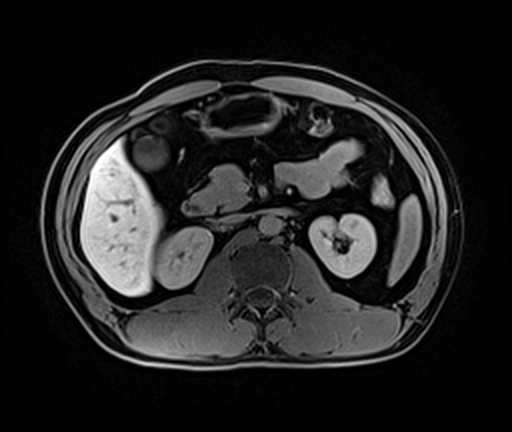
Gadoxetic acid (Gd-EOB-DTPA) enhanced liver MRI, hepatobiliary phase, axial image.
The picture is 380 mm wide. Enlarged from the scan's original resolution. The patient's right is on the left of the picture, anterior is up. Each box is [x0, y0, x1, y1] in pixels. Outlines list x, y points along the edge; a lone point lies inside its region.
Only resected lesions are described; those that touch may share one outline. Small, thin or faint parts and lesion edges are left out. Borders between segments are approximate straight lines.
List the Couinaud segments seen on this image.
Segments V and VI.
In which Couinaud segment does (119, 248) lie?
Segment VI.
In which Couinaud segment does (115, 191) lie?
Segment V.
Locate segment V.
[82, 142, 157, 219].